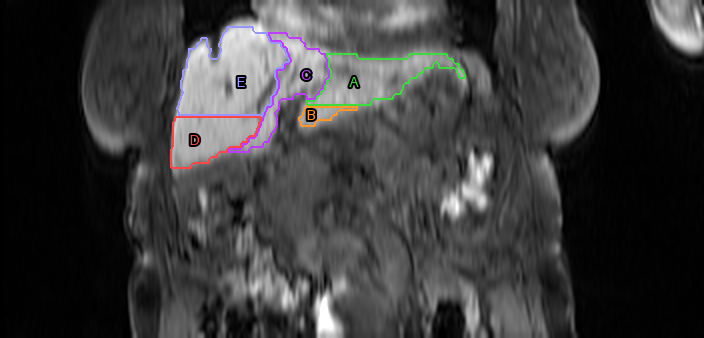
Hepatobiliary-phase MRI of the liver with Gd-EOB-DTPA, coronal reconstruction from the axial series, with lettered outlines.
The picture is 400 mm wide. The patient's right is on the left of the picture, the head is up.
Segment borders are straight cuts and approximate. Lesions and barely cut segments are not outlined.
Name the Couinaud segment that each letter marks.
A: segment II (left lateral section, superior)
B: segment III (left lateral section, inferior)
C: segment IV (left medial section)
D: segment V (right anterior section, inferior)
E: segment VIII (right anterior section, superior)